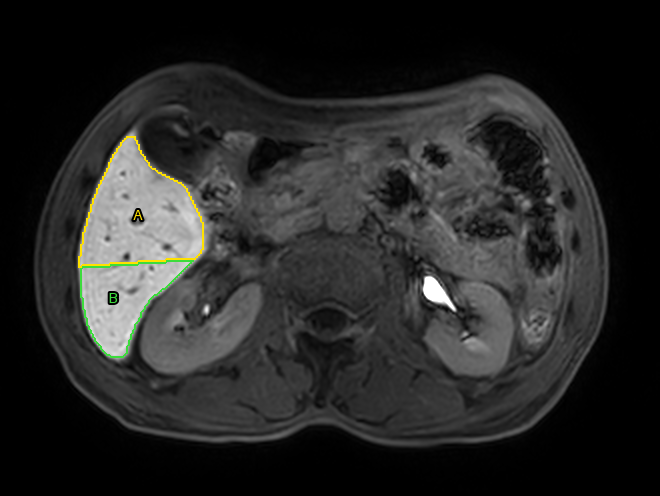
Preoperative liver MRI, hepatobiliary phase (gadoxetate), transverse slice, with lettered outlines.
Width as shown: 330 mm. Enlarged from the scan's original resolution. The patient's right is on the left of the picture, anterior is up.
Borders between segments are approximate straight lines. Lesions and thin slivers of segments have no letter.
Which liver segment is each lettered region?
A: segment V
B: segment VI